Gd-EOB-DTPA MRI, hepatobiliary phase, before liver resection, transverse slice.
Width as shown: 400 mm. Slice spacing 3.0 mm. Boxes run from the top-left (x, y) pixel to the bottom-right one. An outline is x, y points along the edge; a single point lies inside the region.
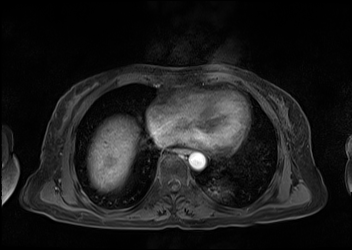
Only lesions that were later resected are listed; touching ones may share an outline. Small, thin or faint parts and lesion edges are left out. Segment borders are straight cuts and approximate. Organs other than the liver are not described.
S7 is seen at outline 128,154 132,154 132,155 128,169 123,178 112,188 103,188 98,185 93,176 90,160. S8: outline 112,118 118,118 129,125 134,137 134,152 90,159 92,147 98,135 105,123. The liver lesion lies at outline 108,156 113,156 114,157 114,158 115,159 115,163 113,165 107,166 105,164 105,160, located in S7, 14 mm across on this slice.